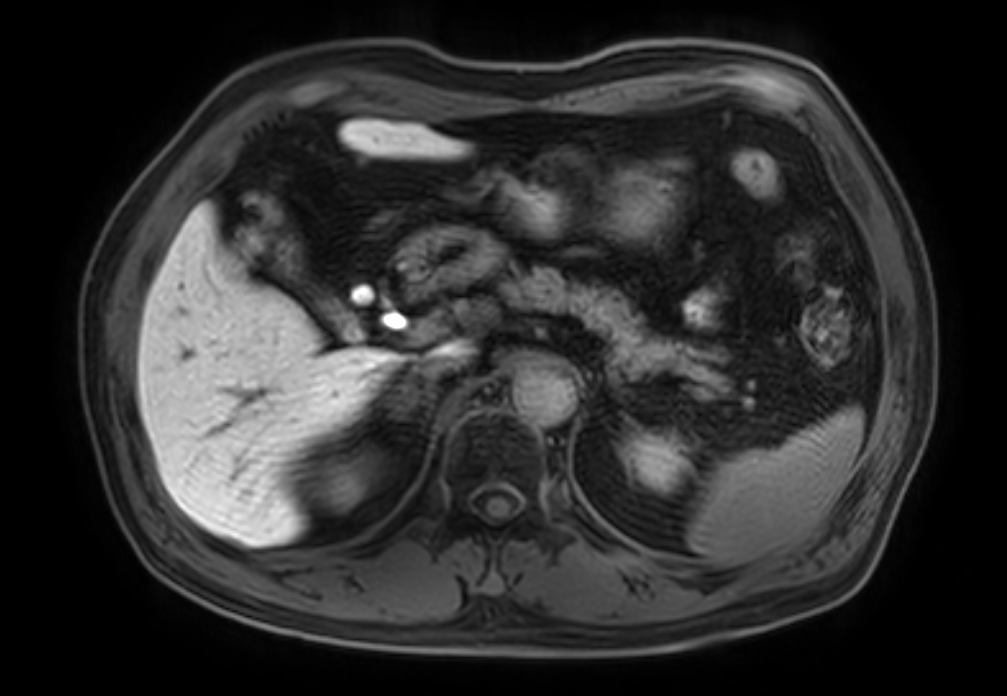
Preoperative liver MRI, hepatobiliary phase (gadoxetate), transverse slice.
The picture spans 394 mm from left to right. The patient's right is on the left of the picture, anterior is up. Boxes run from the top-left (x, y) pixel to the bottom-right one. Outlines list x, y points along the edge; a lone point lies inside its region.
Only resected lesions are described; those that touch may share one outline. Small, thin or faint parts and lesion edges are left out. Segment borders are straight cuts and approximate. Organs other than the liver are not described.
Segment I: outline 455,340 472,343 475,347 475,352 458,357 432,357 423,361 426,353 431,348. Segment III: outline 356,117 425,122 434,131 467,141 477,150 469,156 449,158 401,158 359,152 335,136 343,121. Segment IV is seen at outline 203,199 213,201 212,237 223,258 175,236 187,220 191,207. Segment V is seen at outline 175,237 225,260 246,281 245,273 299,308 329,350 379,347 397,352 404,362 387,371 384,385 363,408 158,477 138,397 138,345 148,288. Segment VI: outline 364,408 338,441 324,445 318,435 281,462 277,485 297,519 295,531 283,542 245,547 204,533 170,502 156,479.